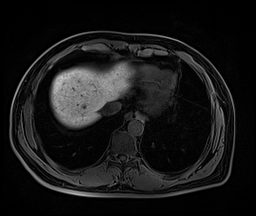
Gd-EOB-DTPA MRI, hepatobiliary phase, before liver resection, transverse slice.
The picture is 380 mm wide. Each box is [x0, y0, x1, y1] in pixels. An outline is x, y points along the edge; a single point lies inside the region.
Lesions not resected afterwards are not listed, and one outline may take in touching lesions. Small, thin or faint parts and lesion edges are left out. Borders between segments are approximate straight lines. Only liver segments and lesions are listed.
{"segment II (left lateral section, superior)": "outline 119,64 125,64 131,69 132,74 129,81 130,84 124,93 114,99 111,99 107,72 110,71", "segment IV (left medial section)": "outline 75,68 84,68 99,72 106,72 110,100 106,101 102,105 54,80 57,76 63,72", "segment VII (right posterior section, superior)": "outline 93,114 97,114 98,117 92,122 78,127 69,126 61,121 68,119 92,115", "segment VIII (right anterior section, superior)": "outline 54,81 102,106 96,111 96,113 60,120 55,113 51,101 51,90"}